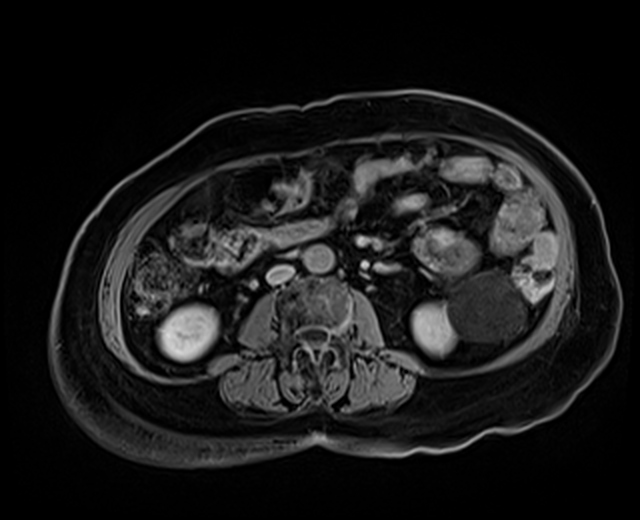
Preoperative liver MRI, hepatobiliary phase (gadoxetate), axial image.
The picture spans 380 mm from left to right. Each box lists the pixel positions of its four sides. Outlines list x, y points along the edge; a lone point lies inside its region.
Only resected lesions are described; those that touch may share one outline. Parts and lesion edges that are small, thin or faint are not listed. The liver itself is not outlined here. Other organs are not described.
The right paraspinal muscle group (erector spinae) occupies left=220, top=358, right=303, bottom=411. The left paraspinal muscle group (erector spinae) is seen at left=326, top=358, right=415, bottom=413.